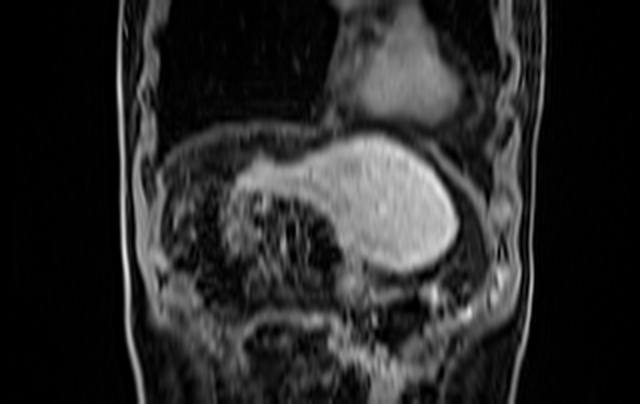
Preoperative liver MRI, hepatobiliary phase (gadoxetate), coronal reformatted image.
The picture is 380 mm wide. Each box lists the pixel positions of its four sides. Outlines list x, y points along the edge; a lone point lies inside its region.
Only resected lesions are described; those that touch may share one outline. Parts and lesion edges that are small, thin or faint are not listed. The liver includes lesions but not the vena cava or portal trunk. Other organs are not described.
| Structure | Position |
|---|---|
| liver | outline (353, 136) (394, 136) (407, 152) (423, 157) (449, 188) (461, 213) (459, 230) (434, 267) (414, 267) (400, 277) (385, 267) (370, 271) (358, 251) (336, 246) (334, 228) (312, 206) (272, 191) (234, 190) (236, 178) (252, 170) (256, 157) (271, 167) (294, 167) (304, 152) (326, 152) |
| hepatic lesion | outline (352, 157) (355, 157) (355, 160) (357, 162) (361, 162) (361, 165) (359, 167) (359, 170) (361, 173) (360, 176) (333, 176) (332, 175) (332, 173) (336, 170) (336, 167) (338, 167) (340, 165) (340, 162) (350, 162) (352, 160); measuring 19 mm on this slice |